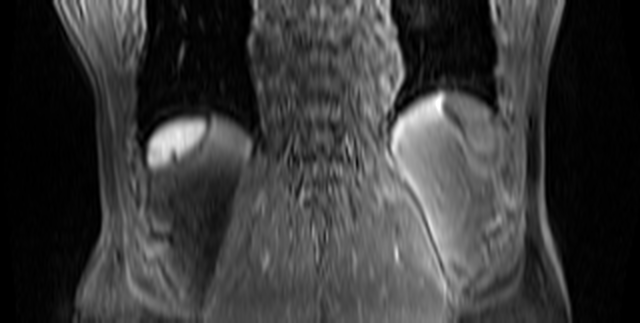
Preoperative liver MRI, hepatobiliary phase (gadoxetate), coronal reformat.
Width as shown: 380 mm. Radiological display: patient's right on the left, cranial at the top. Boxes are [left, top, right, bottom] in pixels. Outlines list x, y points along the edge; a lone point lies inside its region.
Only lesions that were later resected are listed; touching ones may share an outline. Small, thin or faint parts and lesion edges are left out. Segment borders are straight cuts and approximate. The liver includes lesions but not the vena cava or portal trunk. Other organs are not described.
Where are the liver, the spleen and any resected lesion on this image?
The liver lies at [148, 121, 203, 166]. Spleen: [448, 91, 497, 160].
This slice passes through no resected lesion.